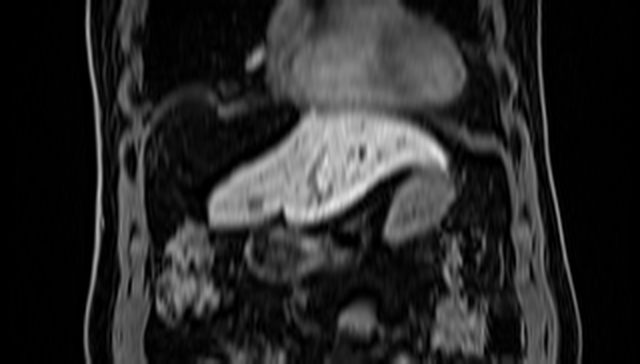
Hepatobiliary-phase MRI of the liver with Gd-EOB-DTPA, coronal reformat.
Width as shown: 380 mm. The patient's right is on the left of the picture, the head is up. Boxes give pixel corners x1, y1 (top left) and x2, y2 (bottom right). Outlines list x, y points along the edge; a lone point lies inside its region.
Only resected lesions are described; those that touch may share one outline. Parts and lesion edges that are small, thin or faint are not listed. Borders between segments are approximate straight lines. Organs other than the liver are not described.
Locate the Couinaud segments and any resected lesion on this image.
Segment II is seen at outline 311,111 384,111 387,116 398,116 401,121 408,121 410,126 418,126 439,147 441,155 438,161 409,161 406,166 389,171 386,176 306,176 310,150 310,127 306,117. Segment III: outline 303,177 375,177 375,180 354,201 349,201 340,211 333,211 331,216 321,216 319,221 288,221 284,203. Segment IV lies at outline 304,117 309,127 305,176 283,206 273,211 271,216 265,216 263,221 239,221 237,226 232,221 212,221 210,203 218,188 235,172 274,152 288,140.
No resected lesion lies on this slice.